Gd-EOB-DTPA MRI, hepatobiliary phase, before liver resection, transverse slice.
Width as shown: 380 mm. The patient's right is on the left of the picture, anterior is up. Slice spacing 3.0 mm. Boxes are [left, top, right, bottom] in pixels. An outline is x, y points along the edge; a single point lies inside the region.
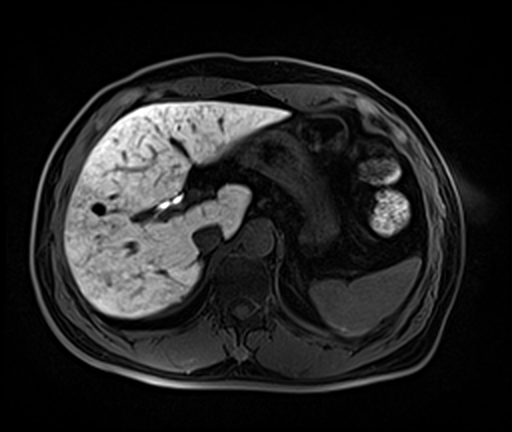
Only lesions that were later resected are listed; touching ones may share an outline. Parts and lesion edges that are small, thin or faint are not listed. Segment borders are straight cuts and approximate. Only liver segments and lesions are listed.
Segment 1: (226, 211). Segment 3 is seen at (206, 128). Segment 4 lies at (138, 146). Segment 5 is seen at (104, 204). Segment 6 is seen at (132, 280).